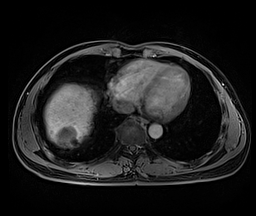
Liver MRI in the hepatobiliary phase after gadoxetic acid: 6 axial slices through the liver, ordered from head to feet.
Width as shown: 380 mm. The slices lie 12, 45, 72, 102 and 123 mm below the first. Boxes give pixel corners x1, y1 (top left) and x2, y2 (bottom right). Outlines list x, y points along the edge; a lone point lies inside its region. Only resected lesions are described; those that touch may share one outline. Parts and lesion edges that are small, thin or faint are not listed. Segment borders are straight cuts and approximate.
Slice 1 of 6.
Cuts segments IV, VII and VIII. Liver lesion 1 at x1=56 y1=126 x2=78 y2=147, located in segment VII, 36 mm across on this slice, hypointense to the surrounding liver. Liver lesion 2 at x1=49 y1=130 x2=53 y2=133, in segment VIII, measuring 7 mm on this slice, hypointense to the surrounding liver.
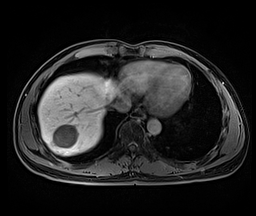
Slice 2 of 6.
Cuts segments II, IV, VII and VIII. Liver lesion 1 at x1=53 y1=124 x2=78 y2=147, lying in segment VII, 42 mm across on this slice, darker than the surrounding parenchyma.
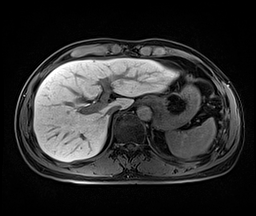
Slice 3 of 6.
Cuts segments I, II, III, IV, V and VI.
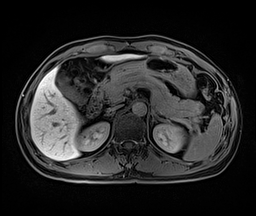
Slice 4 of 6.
Cuts segments III, V and VI.
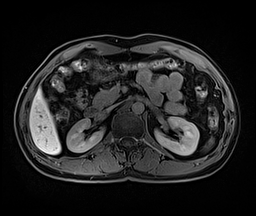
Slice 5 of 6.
Cuts segments V and VI.
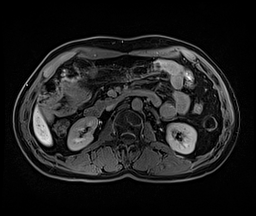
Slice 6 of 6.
Cuts the liver.
Impression: liver lesion 1 in segment VII, up to 42 mm across; liver lesion 2 in segment VIII, up to 7 mm across; later resected.